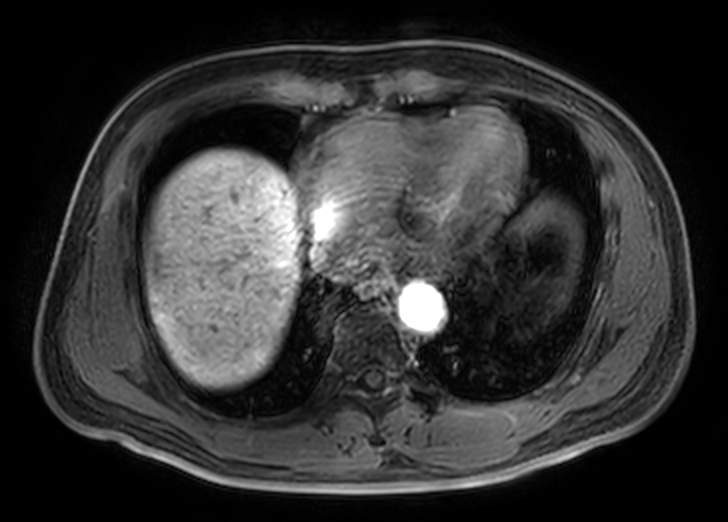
Preoperative liver MRI, hepatobiliary phase (gadoxetate), axial slice.
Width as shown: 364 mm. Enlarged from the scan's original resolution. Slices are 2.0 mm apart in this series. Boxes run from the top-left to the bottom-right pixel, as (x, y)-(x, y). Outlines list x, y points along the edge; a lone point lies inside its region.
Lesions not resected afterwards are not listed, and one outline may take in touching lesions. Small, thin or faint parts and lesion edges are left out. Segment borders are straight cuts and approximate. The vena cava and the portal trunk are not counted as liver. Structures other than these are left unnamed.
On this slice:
- Liver: (148, 150)-(297, 387)
No lesion that was later resected is cut by this slice.